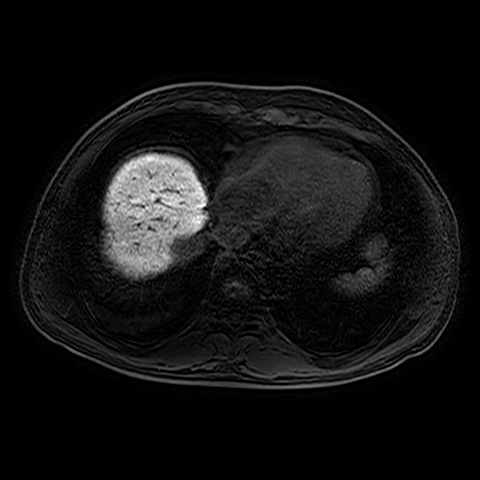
Preoperative liver MRI, hepatobiliary phase (gadoxetate), axial image.
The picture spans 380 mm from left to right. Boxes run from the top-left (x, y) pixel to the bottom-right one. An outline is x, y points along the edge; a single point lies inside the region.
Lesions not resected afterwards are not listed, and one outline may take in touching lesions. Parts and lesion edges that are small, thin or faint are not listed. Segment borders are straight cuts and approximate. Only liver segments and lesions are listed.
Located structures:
- Segment 4: outline 150,154 177,157 189,164 205,197 201,211 133,161
- Segment 7: outline 200,229 205,230 201,252 176,259 143,275 132,276 118,269 107,249 107,247
- Segment 8: outline 131,161 199,210 203,216 204,228 106,246 104,217 109,187 117,173
- Focal liver lesion: outline 196,235 200,235 204,239 201,252 189,257 176,257 171,254 170,249 176,238 180,236 193,237; lying in segment 7; measuring 30 mm on this slice; darker than the surrounding parenchyma